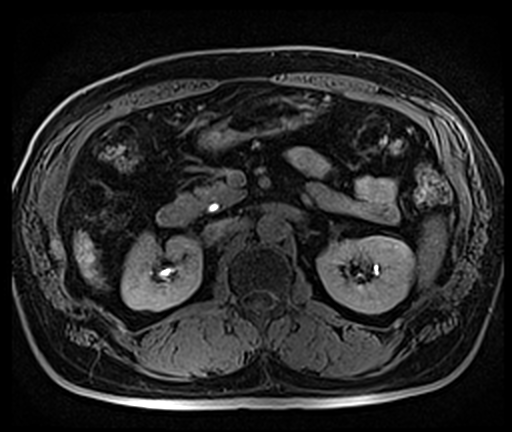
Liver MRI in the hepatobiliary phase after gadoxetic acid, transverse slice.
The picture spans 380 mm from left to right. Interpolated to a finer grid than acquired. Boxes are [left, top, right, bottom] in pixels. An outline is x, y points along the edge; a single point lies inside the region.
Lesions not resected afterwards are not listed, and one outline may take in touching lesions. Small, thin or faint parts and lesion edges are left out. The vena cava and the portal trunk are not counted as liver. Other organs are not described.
Anatomy and findings:
- Liver: outline 78,236 85,236 91,244 91,251 93,252 93,259 91,260 91,263 93,264 95,275 97,276 95,281 93,279 88,279 82,271 80,260 76,255 76,240 78,239
- Spleen: outline 428,222 441,222 445,235 443,236 441,261 433,270 431,277 424,281 420,254 422,253 422,244 424,243 424,234
- Right paraspinal muscle group (erector spinae): outline 190,320 219,320 226,338 236,333 236,320 243,320 255,326 257,339 243,352 241,365 229,373 210,369 201,375 180,375 148,367 138,359 142,340 150,332 160,328 175,332
- Left paraspinal muscle group (erector spinae): outline 272,322 289,324 290,336 302,322 319,322 340,342 344,334 361,330 381,342 381,351 367,369 351,375 330,375 309,367 294,369 280,359 277,347 266,343